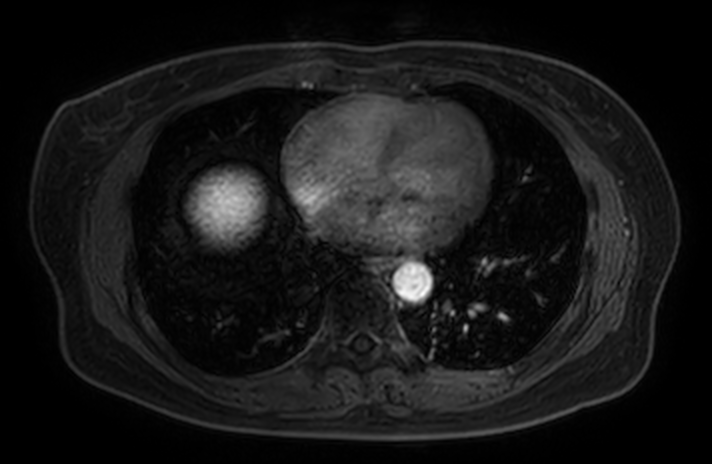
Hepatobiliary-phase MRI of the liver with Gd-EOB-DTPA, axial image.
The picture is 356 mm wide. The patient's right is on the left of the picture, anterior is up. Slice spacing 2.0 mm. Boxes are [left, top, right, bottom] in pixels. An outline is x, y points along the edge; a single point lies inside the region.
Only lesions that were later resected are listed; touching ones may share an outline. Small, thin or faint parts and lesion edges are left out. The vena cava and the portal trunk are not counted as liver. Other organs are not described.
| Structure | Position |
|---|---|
| liver | outline 224,174 251,180 259,198 251,229 233,241 212,239 192,213 192,200 200,184 |
This slice passes through no resected lesion.